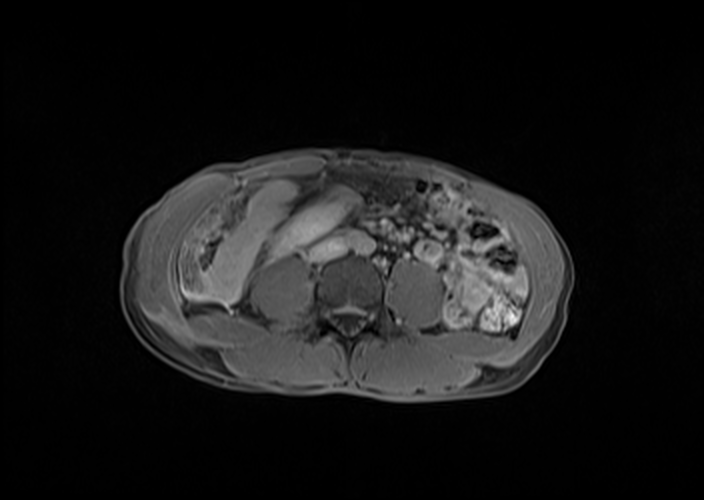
Gadoxetic acid (Gd-EOB-DTPA) enhanced liver MRI, hepatobiliary phase, axial image.
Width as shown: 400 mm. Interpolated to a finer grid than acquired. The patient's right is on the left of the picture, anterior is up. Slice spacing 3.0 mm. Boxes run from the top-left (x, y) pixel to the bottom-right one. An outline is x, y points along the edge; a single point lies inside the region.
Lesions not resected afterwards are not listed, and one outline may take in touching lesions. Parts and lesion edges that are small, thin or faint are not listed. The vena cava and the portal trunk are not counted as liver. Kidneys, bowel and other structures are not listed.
Findings:
- Liver: outline 334,196 353,196 355,203 333,231 301,247 294,247 285,255 272,257 274,240 296,216